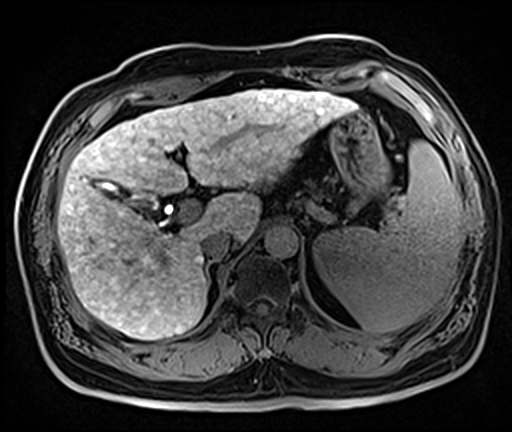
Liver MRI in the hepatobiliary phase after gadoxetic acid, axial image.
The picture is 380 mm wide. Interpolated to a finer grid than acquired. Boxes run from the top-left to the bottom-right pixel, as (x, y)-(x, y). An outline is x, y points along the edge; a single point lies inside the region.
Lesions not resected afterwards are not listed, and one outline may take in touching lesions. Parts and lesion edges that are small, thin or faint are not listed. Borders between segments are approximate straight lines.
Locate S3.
Outline (246, 90) (325, 92) (351, 100) (355, 109) (316, 127) (297, 144) (295, 153) (283, 167) (265, 177) (239, 185) (202, 183) (192, 175) (188, 163) (190, 152) (183, 141) (178, 145) (166, 110).
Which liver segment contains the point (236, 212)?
S1.
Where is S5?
Outline (72, 168) (85, 174) (89, 185) (102, 196) (155, 224) (160, 234) (177, 236) (182, 230) (197, 226) (203, 236) (199, 242) (199, 249) (70, 269) (58, 235) (58, 214) (66, 176).
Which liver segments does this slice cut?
S1, S3, S4, S5 and S6.